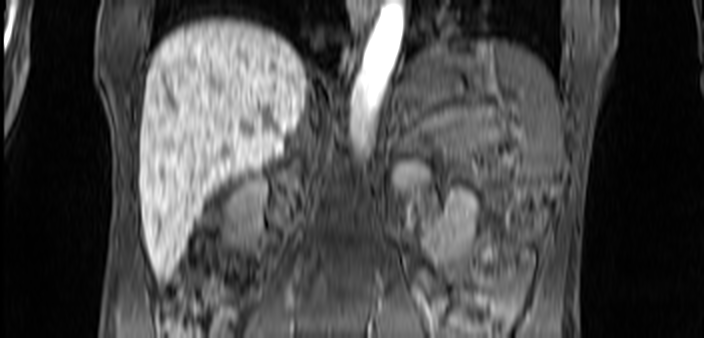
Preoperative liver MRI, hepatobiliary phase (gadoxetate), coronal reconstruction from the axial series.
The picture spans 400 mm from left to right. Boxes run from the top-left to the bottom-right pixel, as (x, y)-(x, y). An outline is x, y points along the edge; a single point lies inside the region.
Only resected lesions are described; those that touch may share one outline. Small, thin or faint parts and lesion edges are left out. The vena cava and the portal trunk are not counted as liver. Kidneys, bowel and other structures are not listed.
The liver is seen at outline (215, 16) (224, 16) (227, 21) (254, 21) (282, 37) (297, 54) (305, 75) (303, 104) (295, 130) (281, 138) (279, 157) (258, 168) (231, 173) (217, 184) (213, 194) (201, 202) (199, 215) (193, 217) (187, 252) (179, 254) (175, 273) (168, 279) (155, 279) (140, 215) (140, 133) (146, 80) (167, 37) (191, 21) (212, 21). Spleen: outline (498, 48) (519, 48) (521, 53) (534, 58) (551, 80) (555, 109) (559, 112) (561, 167) (553, 168) (550, 173) (535, 173) (530, 154) (524, 151) (520, 128) (512, 114) (512, 101) (500, 83) (496, 61).
No resected lesion lies on this slice.